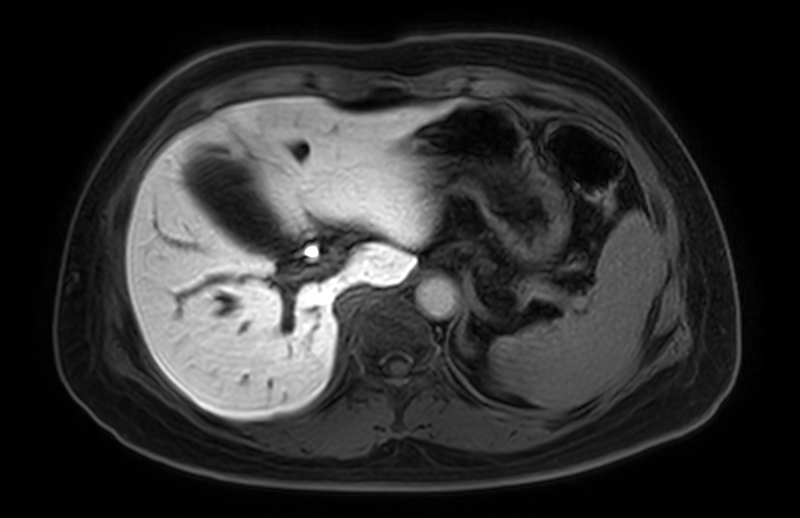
Gadoxetic acid (Gd-EOB-DTPA) enhanced liver MRI, hepatobiliary phase, transverse slice.
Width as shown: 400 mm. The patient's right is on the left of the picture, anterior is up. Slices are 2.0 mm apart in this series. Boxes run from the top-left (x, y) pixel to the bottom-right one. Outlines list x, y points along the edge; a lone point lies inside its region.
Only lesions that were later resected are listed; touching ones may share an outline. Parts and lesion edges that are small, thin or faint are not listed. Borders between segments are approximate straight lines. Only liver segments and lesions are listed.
S1 occupies outline 370,242 389,242 401,246 415,256 415,265 399,283 393,285 354,283 340,289 334,278 352,256. S3 occupies outline 290,98 317,98 352,114 429,108 452,98 471,100 420,125 403,140 403,151 417,164 429,206 429,225 421,241 402,247 371,225 324,213 308,165 310,146 300,137. S4 is seen at outline 276,98 291,102 301,138 291,153 300,162 307,160 325,214 308,215 299,227 288,227 272,209 262,193 254,158 237,139 200,141 181,171 160,157 182,134 211,124 224,110. S5: outline 158,158 181,174 187,193 226,238 271,264 263,281 277,292 279,299 215,305 132,305 126,277 128,228 140,184 and outline 332,278 335,285 339,288 339,291 333,296 333,299 298,299 298,294 304,286 308,284 321,284. S6 occupies outline 268,300 281,302 284,330 292,329 298,300 331,300 335,345 329,377 319,393 295,409 257,417 232,417 210,411 182,391 150,353 134,311.